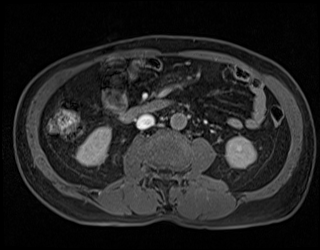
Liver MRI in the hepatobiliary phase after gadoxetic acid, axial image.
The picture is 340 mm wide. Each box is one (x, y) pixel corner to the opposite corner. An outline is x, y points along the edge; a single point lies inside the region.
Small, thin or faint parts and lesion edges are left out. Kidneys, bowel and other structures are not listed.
The right paraspinal muscle group (erector spinae) is seen at (98, 187) to (160, 215). The left paraspinal muscle group (erector spinae) is seen at (169, 185) to (234, 217).